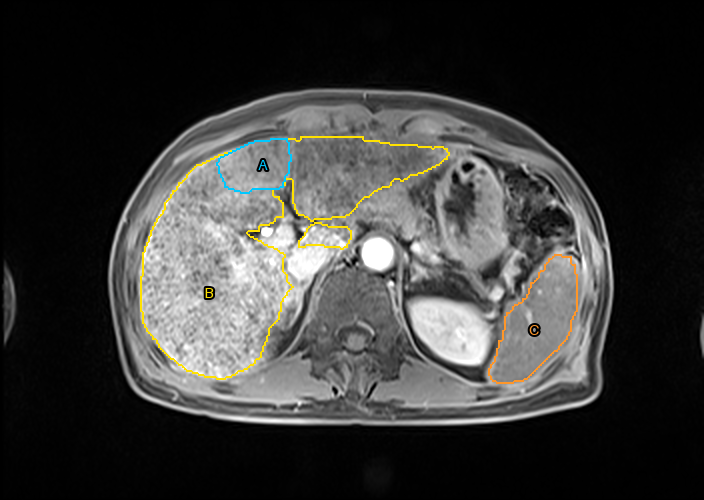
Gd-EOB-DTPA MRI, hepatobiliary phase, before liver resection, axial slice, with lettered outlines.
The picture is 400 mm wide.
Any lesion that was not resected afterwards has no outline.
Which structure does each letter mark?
A: hepatic lesion (later resected)
B: liver
C: spleen